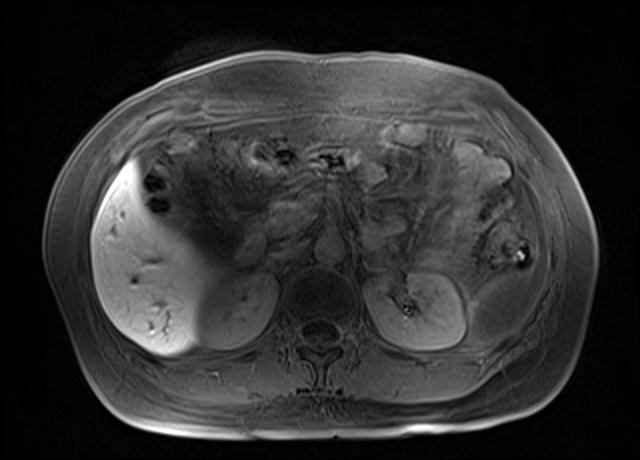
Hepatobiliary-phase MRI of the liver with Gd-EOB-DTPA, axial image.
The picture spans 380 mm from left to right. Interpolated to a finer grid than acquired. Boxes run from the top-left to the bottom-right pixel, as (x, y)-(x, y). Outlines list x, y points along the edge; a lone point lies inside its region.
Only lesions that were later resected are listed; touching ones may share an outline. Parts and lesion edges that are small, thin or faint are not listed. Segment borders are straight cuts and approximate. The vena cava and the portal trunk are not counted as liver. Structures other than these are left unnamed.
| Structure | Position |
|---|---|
| liver | (92, 164)-(203, 353) |
| spleen | (468, 268)-(543, 345) |
| right back muscle group (paraspinal) | outline (274, 346) (285, 354) (286, 370) (294, 364) (311, 368) (313, 381) (307, 389) (296, 387) (289, 395) (270, 393) (267, 397) (212, 397) (182, 385) (170, 375) (172, 372) (215, 374) (218, 368) (259, 360) |
| left back muscle group (paraspinal) | (328, 348)-(475, 395) |
This slice passes through no resected lesion.